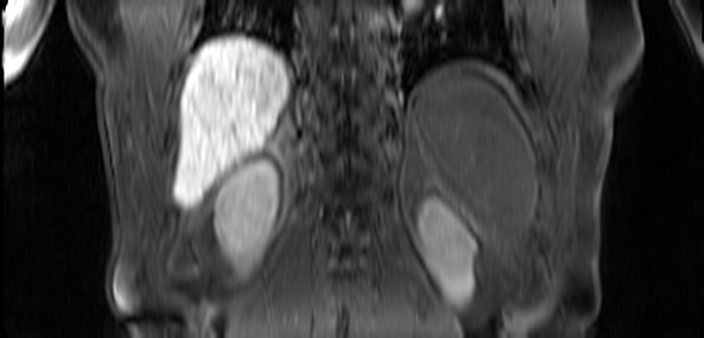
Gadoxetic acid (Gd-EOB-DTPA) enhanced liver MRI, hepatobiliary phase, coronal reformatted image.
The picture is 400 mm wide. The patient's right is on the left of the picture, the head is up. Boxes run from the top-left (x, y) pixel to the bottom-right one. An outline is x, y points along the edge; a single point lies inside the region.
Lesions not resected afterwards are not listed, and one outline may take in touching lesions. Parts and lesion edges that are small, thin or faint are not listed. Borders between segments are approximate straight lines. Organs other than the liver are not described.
Segment VI lies at outline 180,127 271,127 271,130 260,147 245,147 239,157 221,168 217,178 211,180 194,205 179,205 174,194 174,180 182,146. Segment VII lies at outline 223,37 258,42 261,48 275,54 283,83 289,85 289,93 283,96 272,126 180,126 180,117 184,114 184,75 190,72 202,48 208,43 211,47.